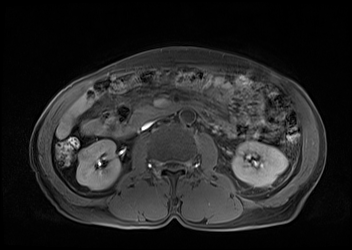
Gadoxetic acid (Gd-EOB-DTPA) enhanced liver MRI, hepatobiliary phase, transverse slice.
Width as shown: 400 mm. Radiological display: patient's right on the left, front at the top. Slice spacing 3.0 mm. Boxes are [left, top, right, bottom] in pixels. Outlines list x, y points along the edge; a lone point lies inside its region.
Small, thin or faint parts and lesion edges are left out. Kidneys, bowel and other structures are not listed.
{"right paraspinal muscle group": "[110, 181, 168, 220]", "left paraspinal muscle group": "[179, 179, 241, 222]"}